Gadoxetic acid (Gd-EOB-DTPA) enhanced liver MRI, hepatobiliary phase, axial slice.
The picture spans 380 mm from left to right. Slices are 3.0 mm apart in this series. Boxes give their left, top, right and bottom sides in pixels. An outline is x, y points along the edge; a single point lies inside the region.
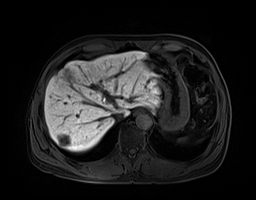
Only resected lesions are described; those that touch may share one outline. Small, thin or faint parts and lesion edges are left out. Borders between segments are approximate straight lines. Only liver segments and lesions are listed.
Couinaud segment I occupies outline (118, 108) (125, 108) (126, 109) (128, 109) (129, 110) (129, 114) (128, 114) (126, 116) (125, 116) (122, 113) (121, 113) (120, 112) (115, 112) (113, 110) (114, 109) (117, 109). Couinaud segment III occupies outline (131, 51) (139, 51) (145, 54) (141, 60) (154, 75) (155, 86) (158, 90) (158, 102) (153, 109) (146, 105) (120, 107) (116, 101) (117, 97) (102, 84) (97, 83) (88, 64) (88, 62) (103, 56). Couinaud segment IV is seen at outline (72, 61) (87, 62) (91, 73) (97, 84) (93, 84) (91, 88) (98, 91) (101, 94) (101, 97) (105, 103) (112, 105) (113, 109) (111, 112) (54, 77) (64, 69) (68, 63). Couinaud segment VII occupies outline (107, 117) (110, 117) (113, 120) (112, 124) (105, 131) (95, 144) (83, 150) (71, 150) (60, 145) (59, 143) (56, 142) (52, 138) (49, 131) (49, 128) (52, 127) (74, 124) (83, 121) (96, 120). Couinaud segment VIII is seen at outline (53, 77) (108, 111) (110, 113) (109, 116) (48, 127) (45, 118) (44, 103) (47, 86). The focal liver lesion lies at outline (61, 133) (66, 133) (69, 135) (69, 136) (70, 137) (70, 143) (69, 144) (69, 145) (68, 145) (67, 146) (62, 146) (61, 145) (60, 145) (60, 144) (57, 139) (57, 137) (58, 136) (58, 135), lying in Couinaud segment VII, 23 mm across on this slice, darker than the surrounding parenchyma.